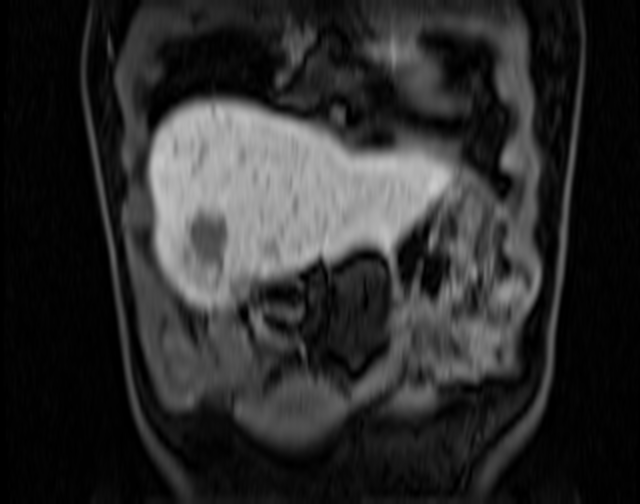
Gadoxetic acid (Gd-EOB-DTPA) enhanced liver MRI, hepatobiliary phase, coronal reconstruction from the axial series.
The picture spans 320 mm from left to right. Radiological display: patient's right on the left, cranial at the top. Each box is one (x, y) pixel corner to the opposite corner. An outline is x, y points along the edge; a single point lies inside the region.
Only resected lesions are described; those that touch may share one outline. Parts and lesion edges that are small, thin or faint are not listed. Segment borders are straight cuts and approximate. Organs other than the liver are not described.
On this slice:
- Segment II: (328, 147) to (447, 182)
- Segment III: (318, 181) to (439, 258)
- Segment IV: outline 215,98 228,98 231,105 258,105 277,119 300,119 303,126 320,126 337,141 319,197 317,257 306,265 291,265 276,279 231,273 228,232 206,215 194,188 192,106 212,105
- Segment V: outline 193,188 201,197 205,215 227,232 227,243 231,246 229,292 235,301 241,295 236,307 195,307 174,281 166,278 166,267 156,243 154,189 and point (231, 352)
- Segment VIII: (150, 105) to (195, 188)
- Lesion: (180, 210) to (227, 272) and (206, 322) to (257, 377); located in segment V; longest diameter 36 mm here (largest piece); darker than the surrounding parenchyma